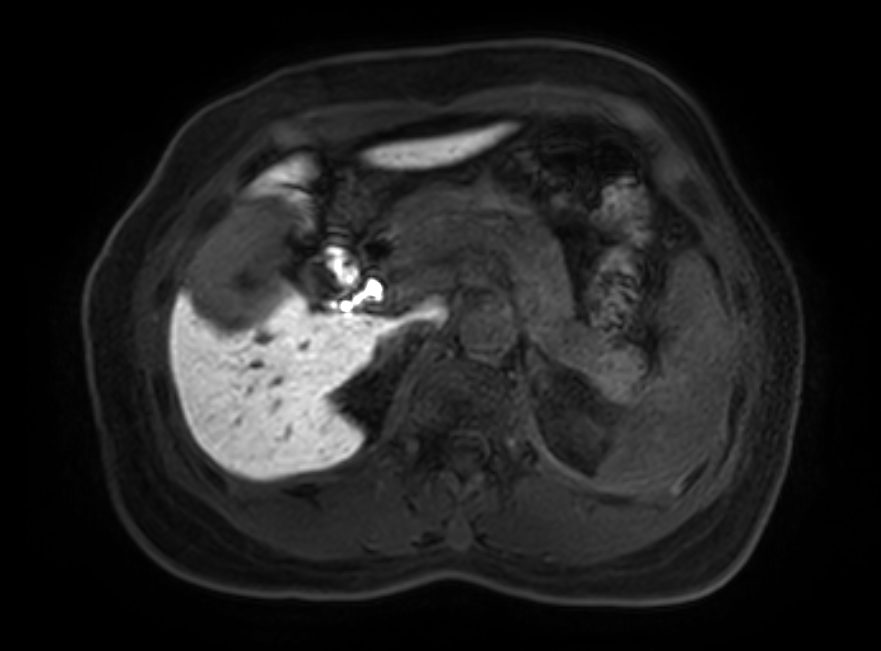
Hepatobiliary-phase MRI of the liver with Gd-EOB-DTPA, transverse slice.
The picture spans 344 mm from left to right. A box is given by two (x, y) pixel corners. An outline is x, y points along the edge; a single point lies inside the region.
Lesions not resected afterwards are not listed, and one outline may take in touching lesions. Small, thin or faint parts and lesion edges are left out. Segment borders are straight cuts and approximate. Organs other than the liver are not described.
Segment III: outline (497, 126) (502, 127) (503, 131) (493, 141) (446, 163) (428, 167) (392, 167) (379, 164) (370, 157) (374, 149) (384, 145) (448, 137). Segment V is seen at outline (263, 195) (281, 197) (299, 209) (289, 258) (277, 273) (305, 300) (311, 314) (353, 311) (390, 318) (400, 326) (380, 332) (370, 348) (178, 388) (170, 330) (179, 283) (196, 245) (225, 211) (240, 200). Segment VI: outline (371, 348) (367, 359) (327, 395) (332, 411) (360, 435) (355, 450) (330, 465) (251, 477) (212, 457) (185, 417) (179, 388). The lesion lies at (186, 195)-(299, 338), located in segment V, measuring 60 mm on this slice, darker than the surrounding parenchyma.